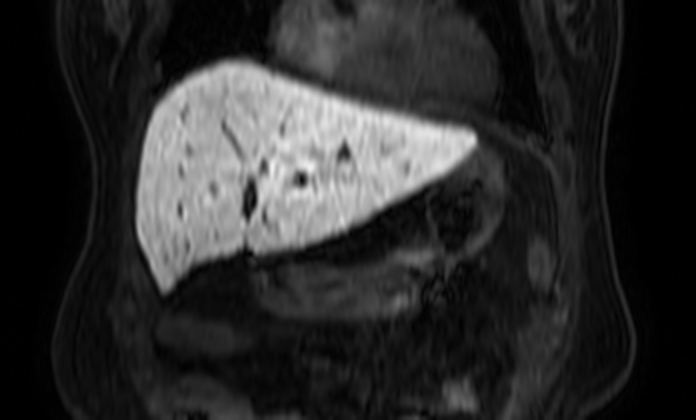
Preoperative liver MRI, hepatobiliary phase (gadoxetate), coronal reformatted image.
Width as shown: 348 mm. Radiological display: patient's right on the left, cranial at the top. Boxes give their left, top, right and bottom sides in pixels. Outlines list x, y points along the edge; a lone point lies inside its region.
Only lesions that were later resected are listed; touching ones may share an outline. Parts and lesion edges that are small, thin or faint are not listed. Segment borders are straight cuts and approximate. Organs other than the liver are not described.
Segment II: outline (314, 88) (369, 108) (406, 112) (433, 124) (468, 128) (475, 142) (460, 159) (288, 159) (292, 145) (312, 122) (310, 101). Segment III: outline (288, 160) (459, 162) (442, 175) (425, 179) (414, 191) (389, 199) (357, 219) (354, 227) (343, 227) (334, 235) (284, 251) (253, 251) (244, 243) (244, 237) (258, 198) (254, 194) (256, 185). Segment IV is seen at outline (227, 60) (313, 88) (311, 122) (282, 167) (266, 175) (274, 165) (261, 163) (245, 173) (243, 250) (199, 259) (172, 287) (159, 287) (148, 256) (184, 240) (186, 229) (172, 189) (140, 167) (142, 149) (162, 101). Segment V lies at outline (140, 168) (171, 189) (173, 206) (179, 209) (185, 229) (184, 239) (152, 255) (144, 254) (134, 226).